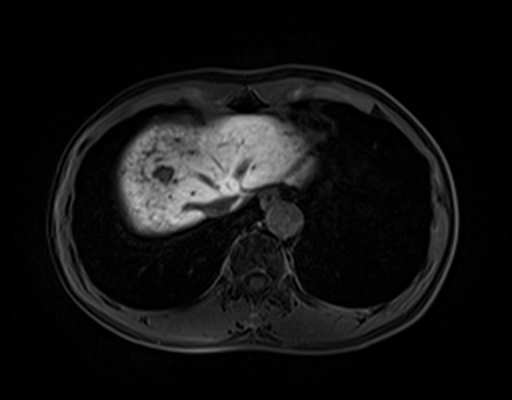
Gadoxetic acid (Gd-EOB-DTPA) enhanced liver MRI, hepatobiliary phase, axial slice.
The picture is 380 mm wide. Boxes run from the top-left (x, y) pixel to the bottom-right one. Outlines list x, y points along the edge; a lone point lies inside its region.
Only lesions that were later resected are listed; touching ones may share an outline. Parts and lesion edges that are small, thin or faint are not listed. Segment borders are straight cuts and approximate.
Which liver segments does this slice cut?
Segments II, IV, VII and VIII.
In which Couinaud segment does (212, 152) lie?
Segment IV.
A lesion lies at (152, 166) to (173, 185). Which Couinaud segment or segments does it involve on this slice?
Segment VIII.
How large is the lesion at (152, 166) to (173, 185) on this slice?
About 17 mm.
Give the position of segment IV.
Outline 222,120 229,122 241,160 239,189 234,189 229,195 220,191 175,153 144,135 154,128 166,126 207,128.
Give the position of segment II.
Outline 234,116 267,116 289,126 303,140 305,155 311,160 307,175 297,183 276,179 249,189 240,189 242,160 228,121 228,118.
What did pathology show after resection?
Hepatic metastasis.